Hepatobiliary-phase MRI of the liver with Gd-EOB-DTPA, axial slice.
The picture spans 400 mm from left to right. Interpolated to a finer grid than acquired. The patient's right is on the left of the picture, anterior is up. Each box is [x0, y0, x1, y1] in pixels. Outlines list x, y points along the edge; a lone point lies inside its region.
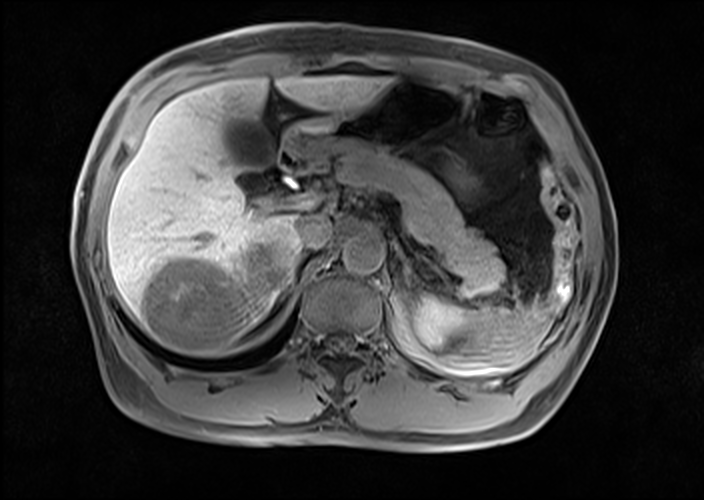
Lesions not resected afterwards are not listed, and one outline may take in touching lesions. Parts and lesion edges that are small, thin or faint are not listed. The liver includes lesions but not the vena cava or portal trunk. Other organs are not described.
{"liver": "[108, 78, 299, 353] and [276, 76, 393, 111]", "spleen": "[470, 312, 545, 363]", "right paraspinal muscle group (erector spinae)": "[168, 362, 333, 417]", "left paraspinal muscle group (erector spinae)": "[344, 368, 505, 425]", "hepatic lesion": "[142, 232, 291, 349]; measuring 95 mm on this slice; darker than the surrounding parenchyma"}